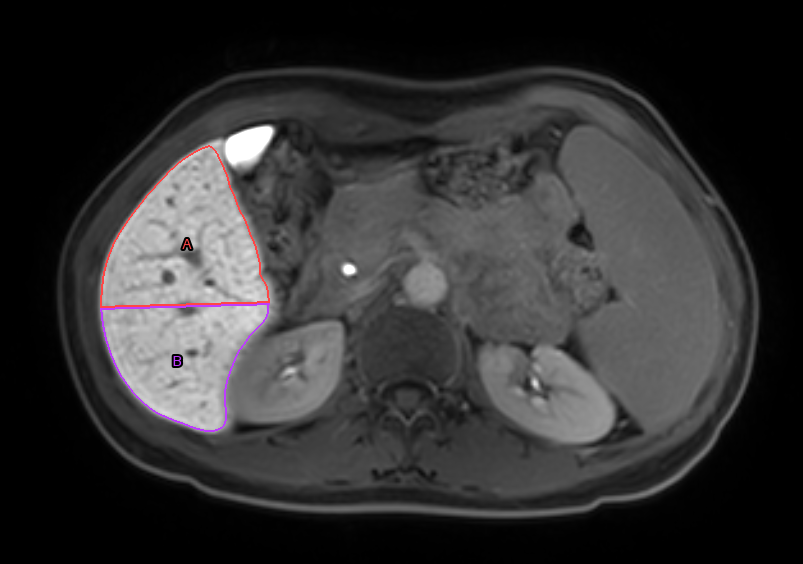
Liver MRI in the hepatobiliary phase after gadoxetic acid, axial image, with lettered outlines.
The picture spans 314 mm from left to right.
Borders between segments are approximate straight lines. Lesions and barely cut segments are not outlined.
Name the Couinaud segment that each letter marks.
A: segment V (right anterior section, inferior)
B: segment VI (right posterior section, inferior)